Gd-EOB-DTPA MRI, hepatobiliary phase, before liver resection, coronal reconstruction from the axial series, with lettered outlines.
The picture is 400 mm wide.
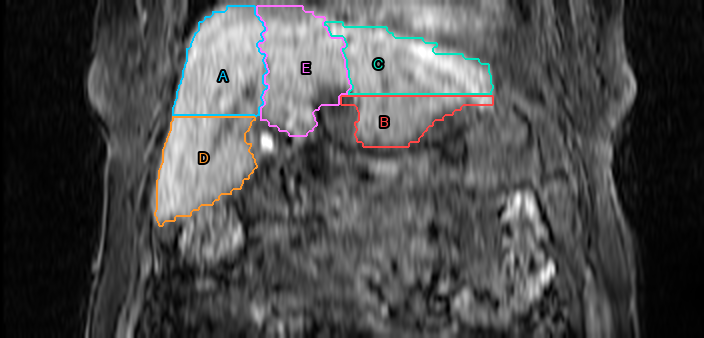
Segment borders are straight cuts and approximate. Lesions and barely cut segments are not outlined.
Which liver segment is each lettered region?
A: segment VIII
B: segment III
C: segment II
D: segment V
E: segment IV